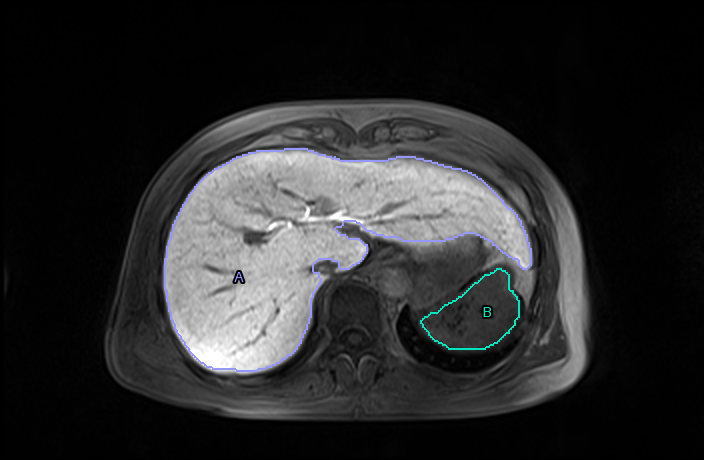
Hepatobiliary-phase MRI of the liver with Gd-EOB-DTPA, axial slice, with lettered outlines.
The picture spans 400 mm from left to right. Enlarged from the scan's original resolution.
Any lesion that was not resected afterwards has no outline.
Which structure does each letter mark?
A: liver
B: spleen